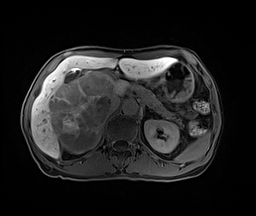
Preoperative liver MRI, hepatobiliary phase (gadoxetate), transverse slice.
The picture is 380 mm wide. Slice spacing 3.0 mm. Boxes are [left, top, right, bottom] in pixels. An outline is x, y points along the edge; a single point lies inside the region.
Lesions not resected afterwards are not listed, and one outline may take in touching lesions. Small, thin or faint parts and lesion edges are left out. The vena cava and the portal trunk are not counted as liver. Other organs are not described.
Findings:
- Liver: outline 69,56 115,57 117,60 114,65 75,69 65,76 65,84 98,70 109,74 115,83 118,79 123,79 129,84 123,94 116,94 119,103 107,118 96,145 81,153 71,153 62,147 59,157 54,157 43,151 34,139 32,109 48,76 and outline 165,57 175,59 178,62 173,63 163,72 161,72 158,75 152,77 138,78 128,76 120,69 120,58 131,58 133,60 150,61
- Spleen: outline 207,133 209,134 209,139 208,140 207,146 205,150 197,158 192,160 177,160 176,159 176,158 179,155 184,152 192,144 195,143 198,139 204,137
- Right paraspinal muscle group: outline 103,153 108,161 113,157 118,159 117,165 111,164 115,171 83,173 64,167 72,166 77,162 82,164 88,158
- Left paraspinal muscle group: outline 142,152 144,152 153,163 161,166 176,167 177,170 170,174 140,174 138,171 127,172 126,168 129,164 127,163 124,165 127,158 131,157 133,159 132,161 134,162 142,154
- Lesion: outline 88,73 102,73 110,77 114,81 119,103 107,117 96,145 81,153 71,153 61,145 58,139 52,124 49,103 60,86 68,84; longest diameter 128 mm here; darker than the surrounding parenchyma